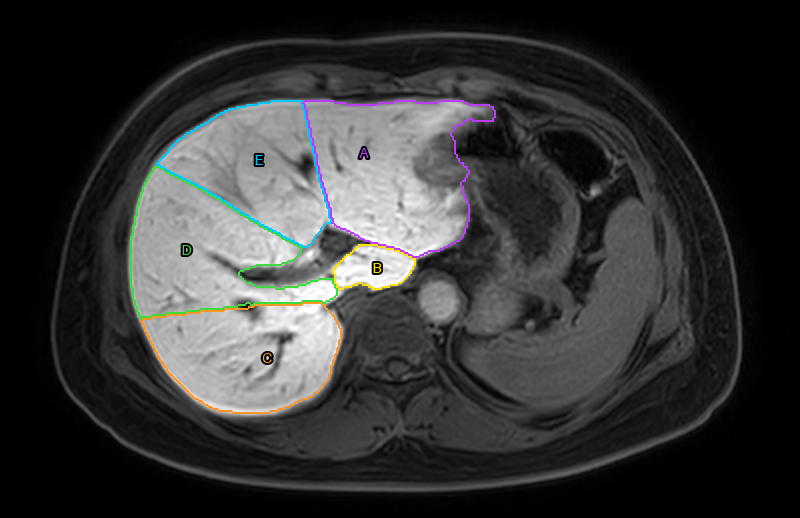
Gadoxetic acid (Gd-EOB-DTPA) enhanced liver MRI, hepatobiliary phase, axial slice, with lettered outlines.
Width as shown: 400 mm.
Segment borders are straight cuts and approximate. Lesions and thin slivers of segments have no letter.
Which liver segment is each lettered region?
A: segment III
B: segment I
C: segment VI
D: segment V
E: segment IV